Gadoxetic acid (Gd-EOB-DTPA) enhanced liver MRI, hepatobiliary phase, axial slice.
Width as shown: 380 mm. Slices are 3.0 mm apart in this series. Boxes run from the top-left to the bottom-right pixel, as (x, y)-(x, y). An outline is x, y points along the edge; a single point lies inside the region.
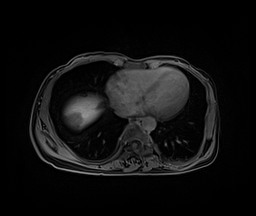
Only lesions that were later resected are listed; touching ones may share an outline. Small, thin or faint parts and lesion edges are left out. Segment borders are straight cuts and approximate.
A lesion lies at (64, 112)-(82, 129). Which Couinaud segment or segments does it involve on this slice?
Couinaud segment VII.
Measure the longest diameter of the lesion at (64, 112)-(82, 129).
About 29 mm.
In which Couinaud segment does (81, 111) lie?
Couinaud segment VII.
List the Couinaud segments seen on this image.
Couinaud segments VII and VIII.
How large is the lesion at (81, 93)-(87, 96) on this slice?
About 10 mm.